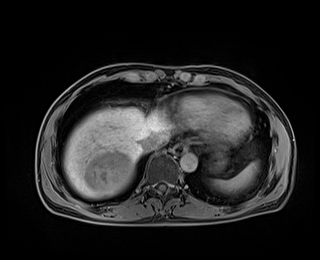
Preoperative liver MRI, hepatobiliary phase (gadoxetate), axial image.
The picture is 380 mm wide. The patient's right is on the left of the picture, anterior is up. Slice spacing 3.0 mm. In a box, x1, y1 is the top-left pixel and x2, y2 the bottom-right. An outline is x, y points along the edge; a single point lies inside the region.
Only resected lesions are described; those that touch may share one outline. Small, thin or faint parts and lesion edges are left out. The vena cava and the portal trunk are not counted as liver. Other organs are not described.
The liver is seen at outline 124,108 133,108 146,118 153,111 156,111 166,117 169,126 166,129 153,130 137,143 141,148 141,154 133,167 133,172 129,181 119,191 112,195 98,198 83,195 75,188 66,175 65,153 67,145 71,140 74,132 88,117 102,111 110,112 116,109. The spleen occupies outline 254,160 256,160 259,163 256,174 245,185 236,190 222,191 214,187 209,181 211,178 223,181 230,181 241,173 246,166. The hepatic lesion occupies outline 114,150 122,152 131,158 133,172 130,179 116,192 96,193 91,191 84,181 85,169 97,154 105,152 111,153, 64 mm across on this slice, hypointense to the surrounding liver.